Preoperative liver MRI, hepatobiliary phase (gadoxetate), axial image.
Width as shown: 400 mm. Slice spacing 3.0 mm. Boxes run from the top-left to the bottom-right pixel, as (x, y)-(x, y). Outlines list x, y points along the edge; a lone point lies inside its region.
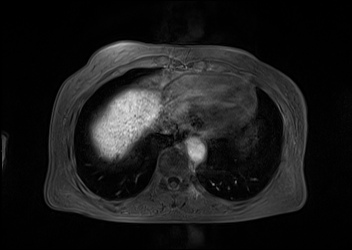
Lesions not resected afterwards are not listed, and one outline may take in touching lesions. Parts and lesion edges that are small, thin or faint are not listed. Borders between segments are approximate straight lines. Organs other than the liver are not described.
Segment 4 occupies outline (130, 90) (145, 90) (152, 92) (157, 96) (159, 110) (154, 118) (125, 94). Segment 7: outline (124, 135) (138, 135) (138, 136) (131, 142) (123, 153) (112, 157) (108, 157) (101, 153) (94, 137). Segment 8 lies at outline (123, 94) (153, 119) (139, 134) (94, 136) (93, 128) (97, 121) (103, 115) (109, 105) (117, 97).
No resected lesion lies on this slice.